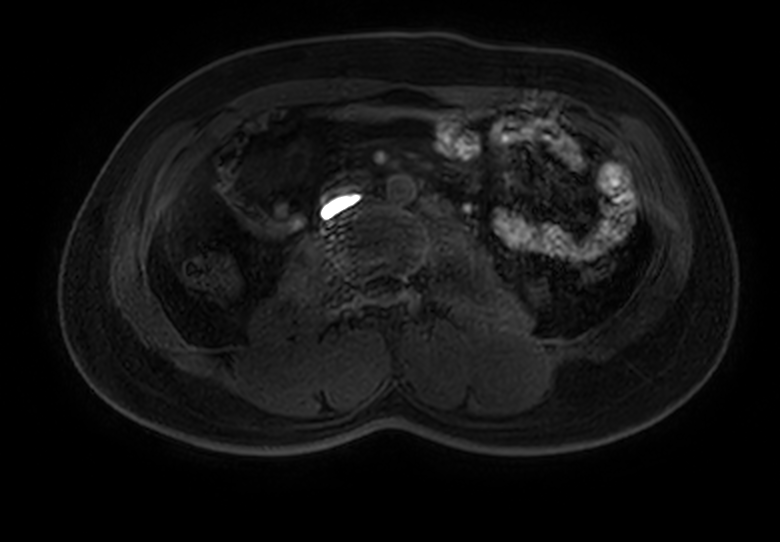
Hepatobiliary-phase MRI of the liver with Gd-EOB-DTPA, transverse slice.
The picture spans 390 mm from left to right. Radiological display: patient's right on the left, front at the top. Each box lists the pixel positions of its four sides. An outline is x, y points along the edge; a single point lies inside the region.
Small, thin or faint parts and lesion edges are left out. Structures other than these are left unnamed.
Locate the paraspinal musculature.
The right paraspinal musculature occupies left=236, top=324, right=387, bottom=413. The left paraspinal musculature is seen at left=404, top=318, right=551, bottom=413.